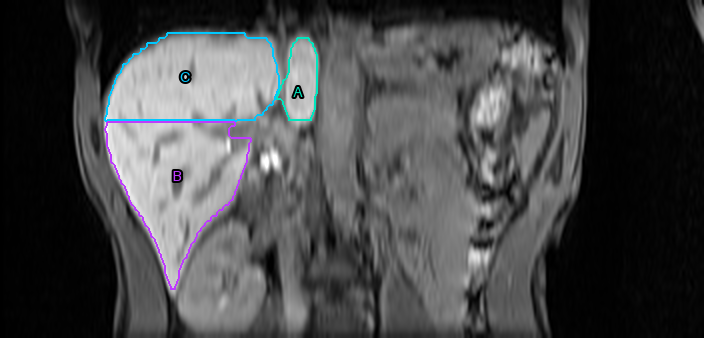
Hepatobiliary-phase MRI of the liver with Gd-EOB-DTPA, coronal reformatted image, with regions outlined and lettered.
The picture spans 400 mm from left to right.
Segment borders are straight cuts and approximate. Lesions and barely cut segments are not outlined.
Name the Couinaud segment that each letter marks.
A: segment 1
B: segment 5
C: segment 8